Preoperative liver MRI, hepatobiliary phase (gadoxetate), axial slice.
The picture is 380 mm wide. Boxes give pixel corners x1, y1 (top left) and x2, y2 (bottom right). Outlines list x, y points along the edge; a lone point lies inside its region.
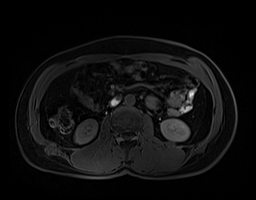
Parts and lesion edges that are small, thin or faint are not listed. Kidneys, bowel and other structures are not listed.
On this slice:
- Right paraspinal musculature: outline 104,146 110,146 112,153 114,147 119,147 125,152 124,159 119,158 120,164 117,167 108,171 87,170 77,168 72,163 71,155 73,153 85,150 94,150
- Left paraspinal musculature: outline 143,143 150,143 158,151 167,147 177,148 183,153 184,159 177,168 166,172 152,172 154,166 148,171 139,171 132,165 134,157 131,156 131,149 139,147 142,152